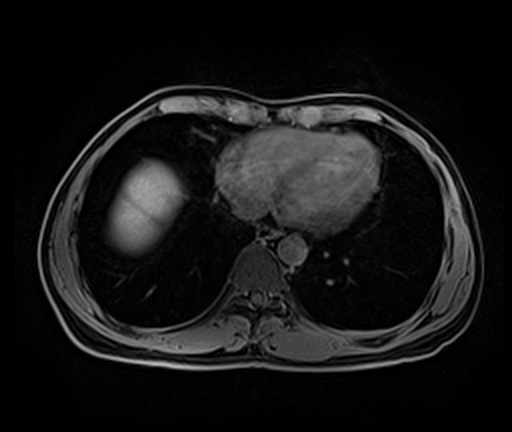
Hepatobiliary-phase MRI of the liver with Gd-EOB-DTPA, axial image.
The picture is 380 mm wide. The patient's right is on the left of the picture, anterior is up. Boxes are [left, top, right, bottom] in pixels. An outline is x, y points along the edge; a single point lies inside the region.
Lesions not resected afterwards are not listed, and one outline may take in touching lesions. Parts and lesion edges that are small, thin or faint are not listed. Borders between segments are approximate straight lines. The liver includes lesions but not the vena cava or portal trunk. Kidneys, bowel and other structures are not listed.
The liver occupies [108, 158, 183, 251].
No resected lesion lies on this slice.